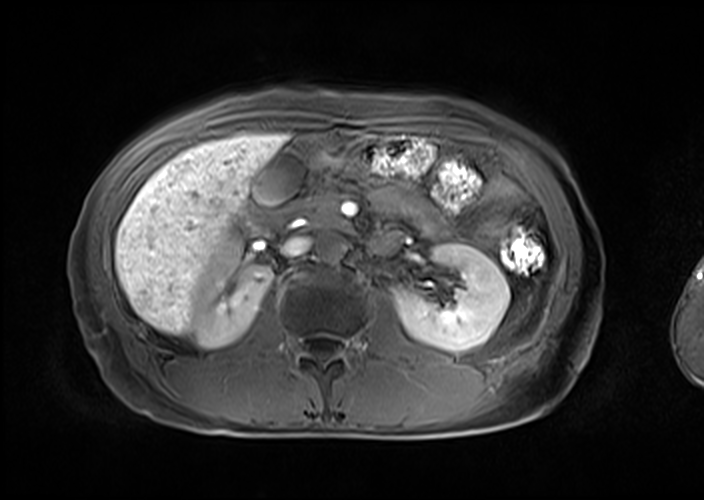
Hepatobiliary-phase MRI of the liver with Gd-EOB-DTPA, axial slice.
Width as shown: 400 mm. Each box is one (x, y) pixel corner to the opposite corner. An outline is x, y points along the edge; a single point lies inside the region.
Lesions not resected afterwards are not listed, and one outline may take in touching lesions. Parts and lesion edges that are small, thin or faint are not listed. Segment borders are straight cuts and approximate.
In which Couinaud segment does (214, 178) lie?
Segment V (right anterior section, inferior).
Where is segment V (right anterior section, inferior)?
(138, 134) to (291, 219).
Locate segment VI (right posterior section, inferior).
(116, 196) to (225, 331).
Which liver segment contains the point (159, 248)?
Segment VI (right posterior section, inferior).
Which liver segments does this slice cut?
Segments V and VI.